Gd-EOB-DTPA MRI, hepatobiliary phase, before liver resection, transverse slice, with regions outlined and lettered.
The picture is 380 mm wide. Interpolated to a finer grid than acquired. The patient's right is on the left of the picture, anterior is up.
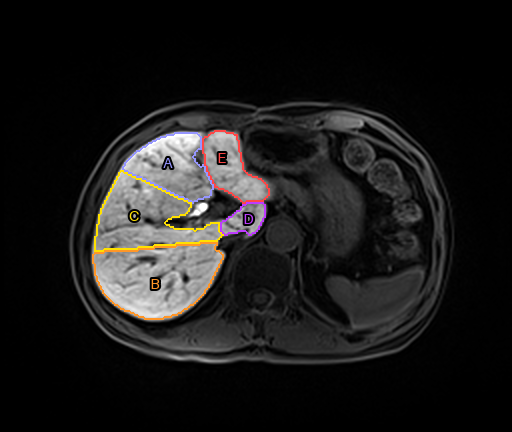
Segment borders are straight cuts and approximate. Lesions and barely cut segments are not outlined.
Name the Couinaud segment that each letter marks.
A: segment IV
B: segment VI
C: segment V
D: segment I
E: segment III